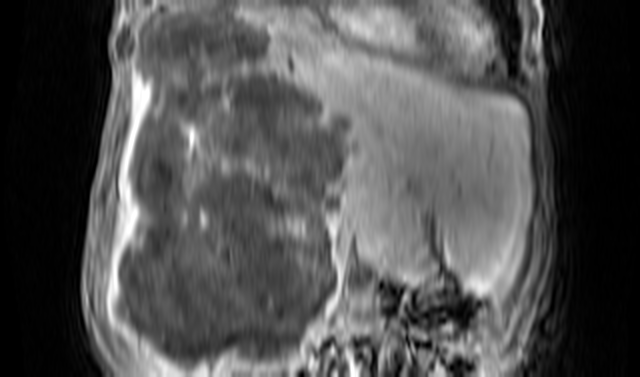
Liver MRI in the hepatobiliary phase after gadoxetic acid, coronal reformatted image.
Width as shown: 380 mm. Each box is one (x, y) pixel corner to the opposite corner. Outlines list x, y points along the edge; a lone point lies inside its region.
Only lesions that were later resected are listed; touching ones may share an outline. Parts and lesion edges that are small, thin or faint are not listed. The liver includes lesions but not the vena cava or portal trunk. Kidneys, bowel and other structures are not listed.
{"liver": "(106, 0) to (535, 376)", "liver lesion": "(110, 0) to (355, 376); 236 mm across on this slice; darker than the surrounding parenchyma"}